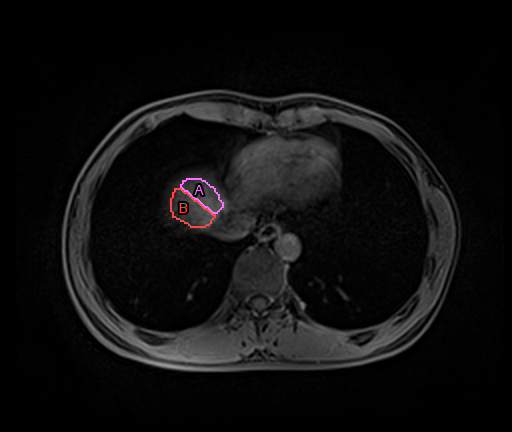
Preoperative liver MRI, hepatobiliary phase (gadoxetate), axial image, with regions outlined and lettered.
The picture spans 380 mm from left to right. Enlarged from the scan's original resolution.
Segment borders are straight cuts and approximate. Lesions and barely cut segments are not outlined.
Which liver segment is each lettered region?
A: segment IV (left medial section)
B: segment VIII (right anterior section, superior)